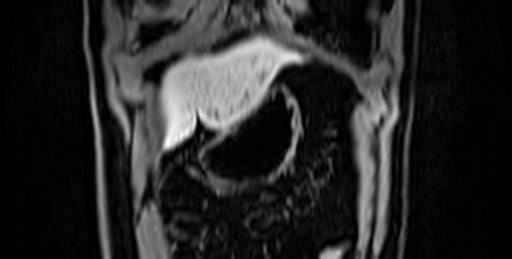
Gadoxetic acid (Gd-EOB-DTPA) enhanced liver MRI, hepatobiliary phase, coronal reformat.
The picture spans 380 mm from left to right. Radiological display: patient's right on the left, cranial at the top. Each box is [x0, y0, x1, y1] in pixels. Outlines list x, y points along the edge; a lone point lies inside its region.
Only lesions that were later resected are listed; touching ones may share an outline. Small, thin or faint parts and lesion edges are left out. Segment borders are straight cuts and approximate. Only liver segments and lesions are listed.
Segment II: [212, 36, 301, 80]. Segment III occupies [198, 81, 269, 128]. Segment IV is seen at outline 216,53 225,55 217,71 197,98 195,124 191,132 174,145 165,145 166,118 162,104 164,74 184,57 214,57.
No lesion that was later resected is cut by this slice.